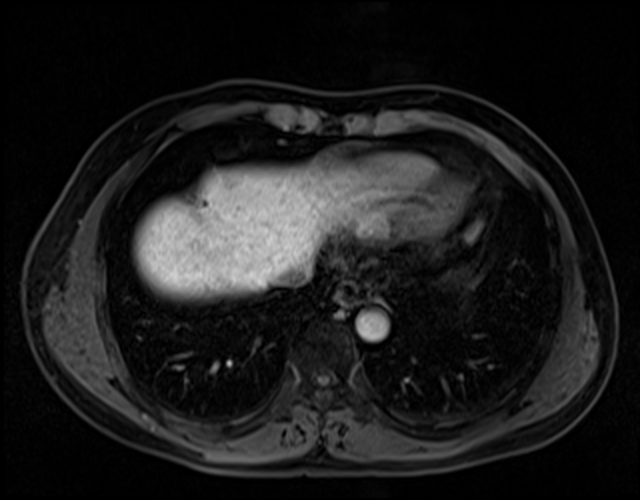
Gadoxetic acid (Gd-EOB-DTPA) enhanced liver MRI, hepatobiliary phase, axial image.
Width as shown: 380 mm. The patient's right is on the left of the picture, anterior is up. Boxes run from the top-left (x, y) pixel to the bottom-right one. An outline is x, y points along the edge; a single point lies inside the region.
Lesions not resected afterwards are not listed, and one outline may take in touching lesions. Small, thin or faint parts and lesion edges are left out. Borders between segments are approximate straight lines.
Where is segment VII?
Outline 142,268 247,270 248,272 281,273 278,273 271,281 268,281 261,287 224,291 223,293 212,293 211,295 174,295 156,287 146,277.
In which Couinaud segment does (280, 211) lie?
Segment IV.
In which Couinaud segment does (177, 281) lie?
Segment VII.
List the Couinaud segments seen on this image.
Segments II, IV, VII and VIII.
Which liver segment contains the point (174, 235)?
Segment VIII.